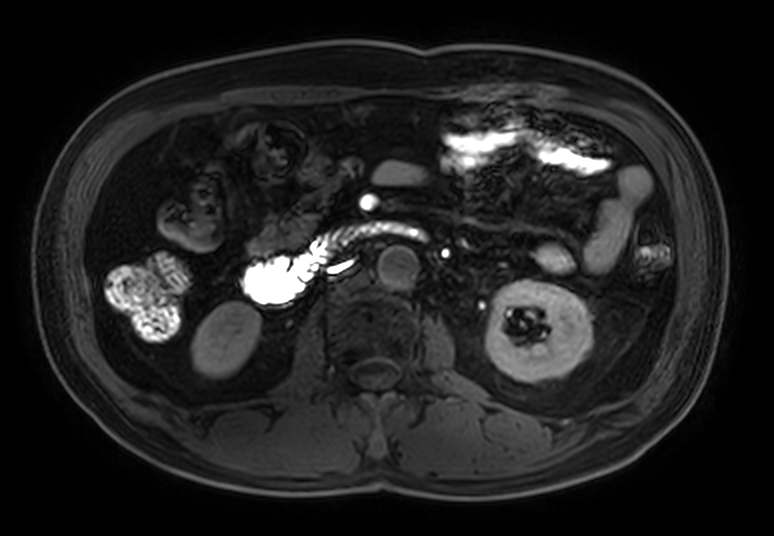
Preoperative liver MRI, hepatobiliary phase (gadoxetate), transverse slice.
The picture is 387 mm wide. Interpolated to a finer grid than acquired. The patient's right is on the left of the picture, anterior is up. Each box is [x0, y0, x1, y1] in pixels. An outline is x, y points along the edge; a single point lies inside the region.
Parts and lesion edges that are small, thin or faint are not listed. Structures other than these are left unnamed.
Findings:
- Right back muscle group (paraspinal): outline 316,386 335,388 347,398 348,406 363,410 367,416 369,431 363,445 357,448 353,471 274,475 228,463 212,453 208,434 216,418 244,408 271,406
- Left back muscle group (paraspinal): outline 418,396 455,396 473,402 482,412 525,418 551,440 551,451 531,465 501,473 444,475 410,471 402,465 402,458 386,433 386,420 394,410